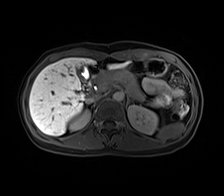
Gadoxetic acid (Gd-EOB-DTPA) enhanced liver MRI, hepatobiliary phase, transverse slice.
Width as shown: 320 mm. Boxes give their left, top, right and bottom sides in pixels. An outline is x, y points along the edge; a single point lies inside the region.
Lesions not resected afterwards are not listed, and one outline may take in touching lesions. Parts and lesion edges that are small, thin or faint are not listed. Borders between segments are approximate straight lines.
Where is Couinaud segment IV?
Outline (74, 59) (90, 59) (91, 60) (94, 61) (94, 62) (93, 63) (88, 63) (87, 62) (81, 62) (79, 64) (76, 64) (76, 62) (75, 61) (75, 60).
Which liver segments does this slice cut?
Couinaud segments III, IV, V and VI.
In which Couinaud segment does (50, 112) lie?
Couinaud segment VI.